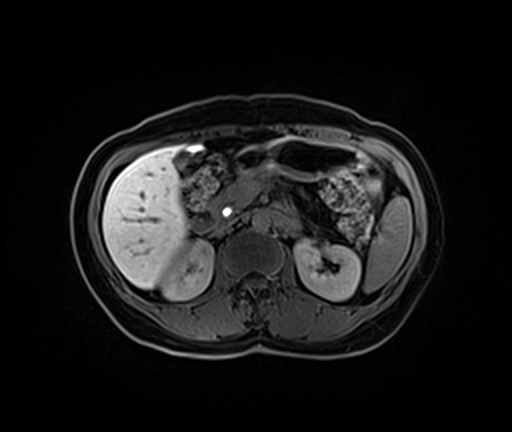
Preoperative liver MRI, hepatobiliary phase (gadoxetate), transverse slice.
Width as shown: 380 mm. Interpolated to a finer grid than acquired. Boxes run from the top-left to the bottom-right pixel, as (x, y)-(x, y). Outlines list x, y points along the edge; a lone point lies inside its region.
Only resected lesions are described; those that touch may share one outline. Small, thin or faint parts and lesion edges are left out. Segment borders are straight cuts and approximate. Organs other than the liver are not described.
Couinaud segment V: outline (162, 148) (175, 148) (175, 155) (171, 161) (179, 178) (177, 203) (185, 223) (104, 219) (106, 198) (114, 180) (138, 158). Couinaud segment VI is seen at outline (102, 220) (185, 224) (185, 233) (157, 281) (151, 287) (140, 287) (132, 283) (112, 259) (104, 239).